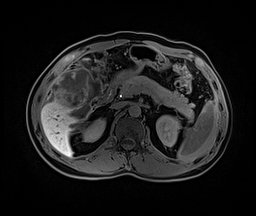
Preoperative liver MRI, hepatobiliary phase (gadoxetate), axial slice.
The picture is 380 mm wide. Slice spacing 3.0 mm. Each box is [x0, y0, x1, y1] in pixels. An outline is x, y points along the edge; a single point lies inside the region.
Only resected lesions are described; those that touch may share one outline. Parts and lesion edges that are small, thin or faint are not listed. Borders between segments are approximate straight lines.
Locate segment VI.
Outline 75,116 86,117 77,124 74,124 69,129 68,143 70,149 74,153 71,157 69,157 59,152 50,142 42,128 41,117.
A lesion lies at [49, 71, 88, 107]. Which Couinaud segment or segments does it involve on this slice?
Segment V.
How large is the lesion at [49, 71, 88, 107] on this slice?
About 65 mm.
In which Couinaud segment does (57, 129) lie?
Segment VI.
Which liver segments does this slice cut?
Segments V and VI.
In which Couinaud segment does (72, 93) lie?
Segment V.
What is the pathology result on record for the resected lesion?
Hepatocellular carcinoma.